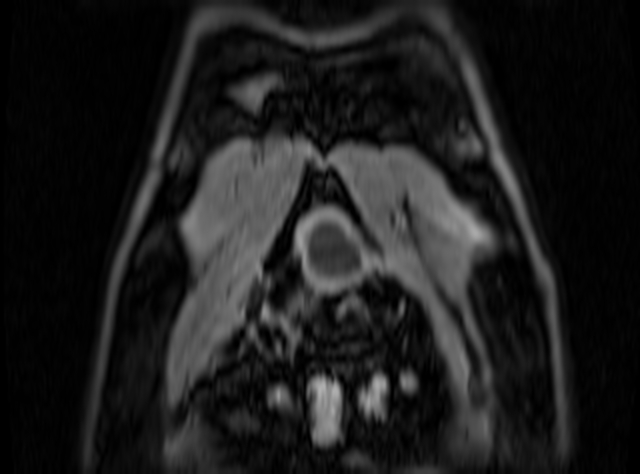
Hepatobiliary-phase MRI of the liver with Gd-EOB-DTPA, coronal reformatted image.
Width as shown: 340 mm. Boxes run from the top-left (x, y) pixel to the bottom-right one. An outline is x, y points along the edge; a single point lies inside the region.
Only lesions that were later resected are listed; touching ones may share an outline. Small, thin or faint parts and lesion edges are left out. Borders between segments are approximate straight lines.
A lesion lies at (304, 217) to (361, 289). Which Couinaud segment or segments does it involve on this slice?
Segment III.
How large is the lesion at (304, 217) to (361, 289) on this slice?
About 43 mm.
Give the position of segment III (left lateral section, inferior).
Outline 311,204 338,204 357,225 357,235 363,238 363,248 371,258 371,268 360,276 358,289 294,288 295,283 306,281 302,271 296,268 300,251 296,248 294,225 302,222.
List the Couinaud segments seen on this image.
Segment III.
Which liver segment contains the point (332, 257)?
Segment III (left lateral section, inferior).